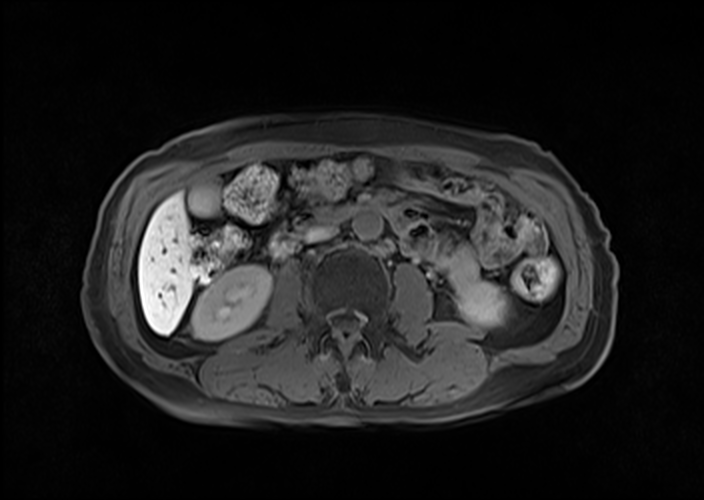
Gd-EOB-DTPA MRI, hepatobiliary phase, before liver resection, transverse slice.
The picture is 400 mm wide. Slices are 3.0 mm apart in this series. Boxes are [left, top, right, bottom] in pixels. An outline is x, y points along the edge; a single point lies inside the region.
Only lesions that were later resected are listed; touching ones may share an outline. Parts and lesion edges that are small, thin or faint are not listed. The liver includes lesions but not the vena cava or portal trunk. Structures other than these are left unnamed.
The liver lies at [138, 190, 191, 335]. The right paraspinal muscle group (erector spinae) lies at [198, 346, 331, 407]. Left paraspinal muscle group (erector spinae): [350, 348, 481, 405].